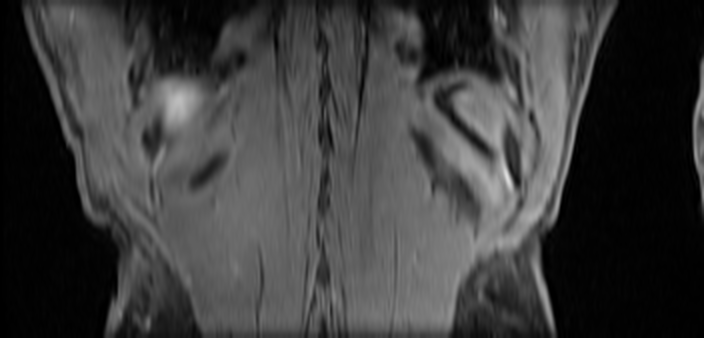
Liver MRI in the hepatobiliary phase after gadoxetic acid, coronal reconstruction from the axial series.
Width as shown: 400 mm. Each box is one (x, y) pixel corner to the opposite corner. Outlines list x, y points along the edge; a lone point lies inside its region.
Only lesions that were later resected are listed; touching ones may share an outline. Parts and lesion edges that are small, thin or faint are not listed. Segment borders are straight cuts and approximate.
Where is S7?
(174, 97).
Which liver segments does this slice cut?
S7.